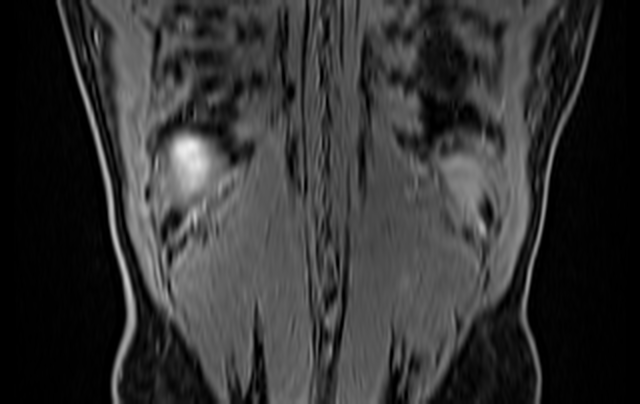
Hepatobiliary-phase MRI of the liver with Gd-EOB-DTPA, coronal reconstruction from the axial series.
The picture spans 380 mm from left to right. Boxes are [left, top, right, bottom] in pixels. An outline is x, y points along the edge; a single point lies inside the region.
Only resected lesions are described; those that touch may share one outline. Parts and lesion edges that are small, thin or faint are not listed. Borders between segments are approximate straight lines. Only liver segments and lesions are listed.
{"segment VI": "(190, 178)", "segment VII": "(187, 153)"}
No resected lesion lies on this slice.